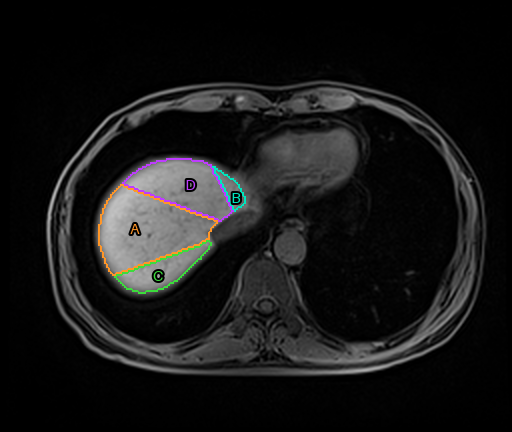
Preoperative liver MRI, hepatobiliary phase (gadoxetate), transverse slice, with regions outlined and lettered.
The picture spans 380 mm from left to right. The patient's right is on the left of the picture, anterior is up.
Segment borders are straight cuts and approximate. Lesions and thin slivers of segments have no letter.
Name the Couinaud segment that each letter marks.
A: segment VIII (right anterior section, superior)
B: segment II (left lateral section, superior)
C: segment VII (right posterior section, superior)
D: segment IV (left medial section)